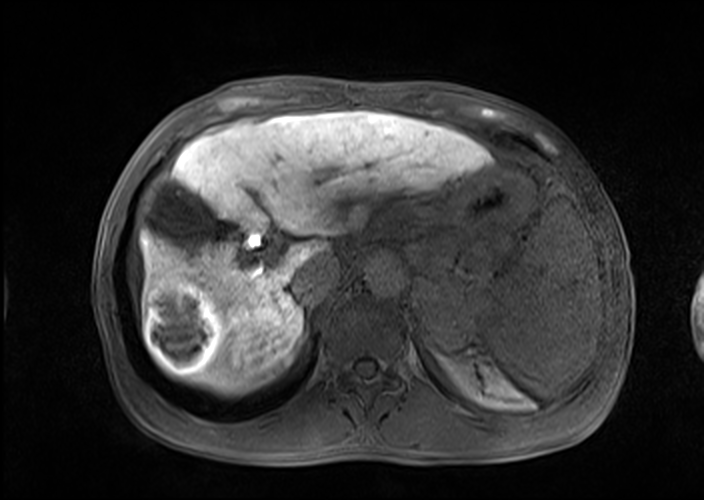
Preoperative liver MRI, hepatobiliary phase (gadoxetate), transverse slice.
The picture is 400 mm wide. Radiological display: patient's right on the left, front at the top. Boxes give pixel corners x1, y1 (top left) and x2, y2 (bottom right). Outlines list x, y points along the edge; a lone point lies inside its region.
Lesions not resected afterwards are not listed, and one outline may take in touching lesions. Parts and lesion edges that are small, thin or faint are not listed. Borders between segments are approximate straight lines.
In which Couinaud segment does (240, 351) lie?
Segment VII.
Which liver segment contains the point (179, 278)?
Segment VIII.
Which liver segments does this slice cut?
Segments I, III, IV, VII and VIII.
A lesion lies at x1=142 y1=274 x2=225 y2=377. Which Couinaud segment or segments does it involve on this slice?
Segment VII with extension into segment VIII.
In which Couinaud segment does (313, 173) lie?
Segment III.
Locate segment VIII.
Outline 142,226 163,228 186,242 233,240 244,260 266,264 281,264 287,260 292,266 301,267 293,272 287,284 291,295 142,325 138,309 138,288 144,267 144,258 138,249 138,230.
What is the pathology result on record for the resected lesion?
Hepatocellular carcinoma.